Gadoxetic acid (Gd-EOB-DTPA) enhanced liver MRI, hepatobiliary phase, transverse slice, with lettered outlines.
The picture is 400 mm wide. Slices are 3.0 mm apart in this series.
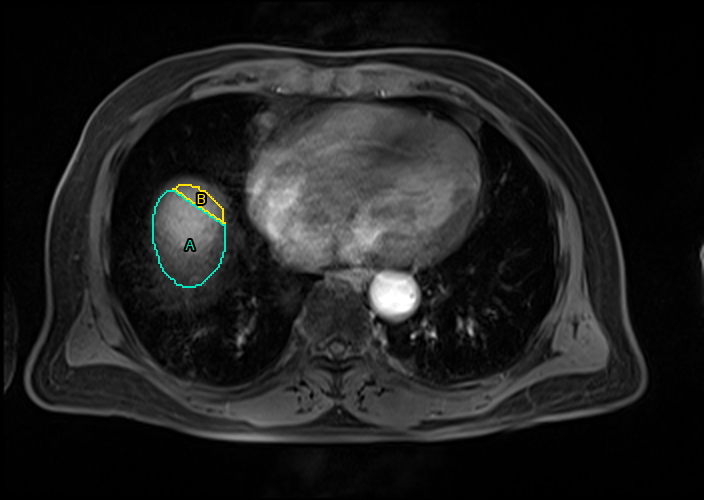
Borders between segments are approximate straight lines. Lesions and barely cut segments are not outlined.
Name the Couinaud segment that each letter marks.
A: S8
B: S4